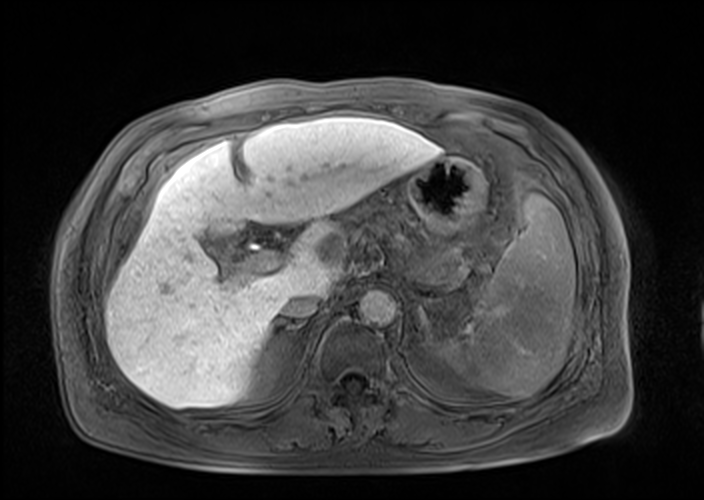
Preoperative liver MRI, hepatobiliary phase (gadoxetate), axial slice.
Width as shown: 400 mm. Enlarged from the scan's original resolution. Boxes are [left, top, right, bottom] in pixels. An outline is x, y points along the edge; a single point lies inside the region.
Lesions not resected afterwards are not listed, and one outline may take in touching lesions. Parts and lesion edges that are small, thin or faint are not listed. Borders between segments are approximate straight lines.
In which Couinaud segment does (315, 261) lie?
Segment I.
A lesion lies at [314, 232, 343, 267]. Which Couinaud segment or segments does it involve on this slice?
Segment I.
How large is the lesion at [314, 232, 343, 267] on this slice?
About 21 mm.
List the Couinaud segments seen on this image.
Segments I, III, IV, V and VI.
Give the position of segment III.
Outline 318,118 371,118 393,122 425,136 445,153 370,191 363,203 341,213 314,217 299,225 248,221 248,204 240,185 246,177 242,159 244,140 264,126 297,124.
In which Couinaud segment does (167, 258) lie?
Segment V.
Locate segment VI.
Outline 116,282 133,284 134,288 144,290 239,304 238,308 273,312 275,315 269,322 273,329 251,368 251,391 229,407 170,407 140,389 116,365 108,345 106,306.